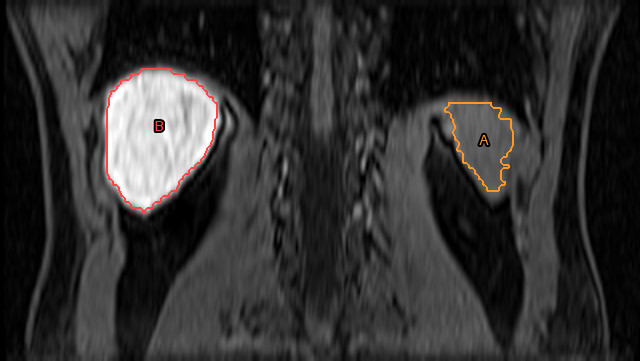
Gadoxetic acid (Gd-EOB-DTPA) enhanced liver MRI, hepatobiliary phase, coronal reformat, with lettered outlines.
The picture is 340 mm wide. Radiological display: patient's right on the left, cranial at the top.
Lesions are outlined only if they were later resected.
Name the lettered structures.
A: spleen
B: liver